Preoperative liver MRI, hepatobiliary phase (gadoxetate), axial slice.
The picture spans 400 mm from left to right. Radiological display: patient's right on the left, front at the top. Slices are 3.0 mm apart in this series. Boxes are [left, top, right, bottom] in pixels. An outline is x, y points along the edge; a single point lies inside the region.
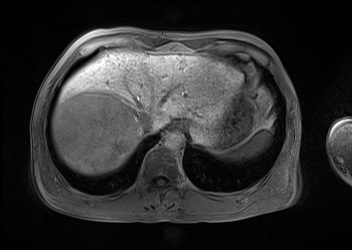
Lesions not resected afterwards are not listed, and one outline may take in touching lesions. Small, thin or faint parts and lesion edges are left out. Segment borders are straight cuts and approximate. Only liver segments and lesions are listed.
Segment I: [150, 111, 171, 132]. Segment II is seen at outline 178,56 197,57 207,62 214,62 227,70 241,76 241,88 226,99 223,111 210,124 202,124 184,117 172,117 165,110 158,110. Segment IV: outline 115,51 132,52 141,55 171,55 177,57 157,110 152,113 144,112 107,55 108,53. Segment VII occupies outline 81,69 88,73 141,119 140,133 135,146 129,155 116,167 99,174 87,174 71,168 61,160 53,144 53,113 56,102 59,94 68,81. Segment VIII: outline 102,54 106,54 145,115 140,117 82,67. The lesion occupies [52, 91, 137, 172], located in segment VII, longest diameter 98 mm here, hypointense to the surrounding liver.